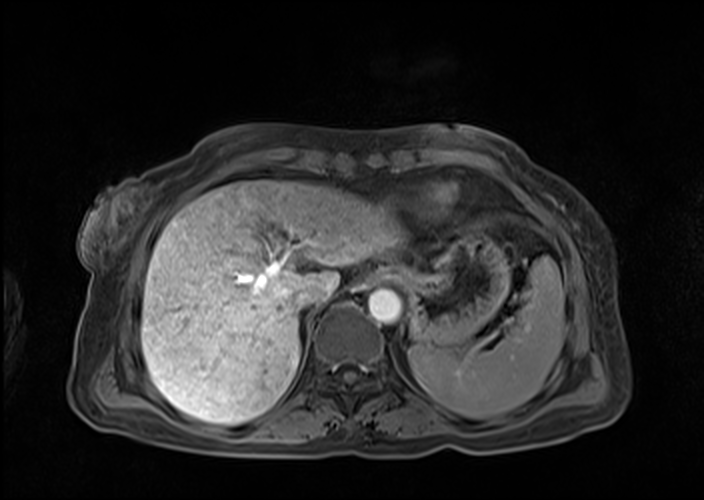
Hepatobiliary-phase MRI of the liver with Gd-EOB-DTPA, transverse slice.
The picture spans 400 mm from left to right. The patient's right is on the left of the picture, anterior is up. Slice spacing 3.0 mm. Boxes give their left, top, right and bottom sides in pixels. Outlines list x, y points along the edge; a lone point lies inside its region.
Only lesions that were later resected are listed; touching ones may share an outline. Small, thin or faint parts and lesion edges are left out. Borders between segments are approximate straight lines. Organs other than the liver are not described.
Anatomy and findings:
- S1: outline (322, 270) (333, 270) (334, 272) (339, 272) (339, 285) (331, 292) (331, 295) (329, 293) (324, 293) (315, 287) (300, 287) (298, 285) (298, 280) (304, 274) (307, 274) (308, 272) (321, 272)
- S2: outline (290, 184) (315, 184) (335, 190) (373, 210) (385, 222) (385, 227) (399, 234) (401, 239) (393, 247) (345, 267) (304, 257) (306, 250) (296, 223)
- S4: outline (234, 182) (289, 184) (295, 223) (305, 250) (301, 266) (303, 275) (299, 279) (241, 249) (172, 221) (172, 216) (190, 200)
- S7: outline (284, 298) (293, 298) (291, 301) (299, 310) (299, 359) (285, 391) (257, 417) (235, 425) (202, 421) (174, 407) (152, 383) (140, 351) (142, 314)
- S8: outline (170, 220) (241, 250) (287, 272) (288, 276) (291, 274) (299, 289) (293, 297) (283, 299) (142, 313) (146, 266)
No resected lesion lies on this slice.